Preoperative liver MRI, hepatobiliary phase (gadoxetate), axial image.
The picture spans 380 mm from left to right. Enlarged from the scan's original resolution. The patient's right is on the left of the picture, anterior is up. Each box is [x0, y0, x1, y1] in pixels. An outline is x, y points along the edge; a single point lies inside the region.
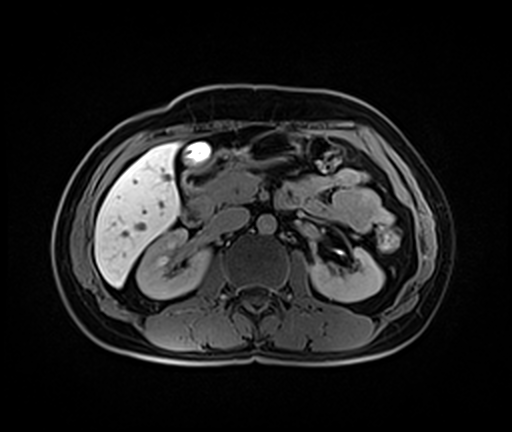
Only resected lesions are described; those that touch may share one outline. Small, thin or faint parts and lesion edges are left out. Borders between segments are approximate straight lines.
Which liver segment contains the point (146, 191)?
Segment V.
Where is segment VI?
Outline 148,220 173,221 139,252 123,283 119,287 112,285 102,275 96,263 96,222.
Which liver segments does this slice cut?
Segments V and VI.
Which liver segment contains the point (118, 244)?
Segment VI.